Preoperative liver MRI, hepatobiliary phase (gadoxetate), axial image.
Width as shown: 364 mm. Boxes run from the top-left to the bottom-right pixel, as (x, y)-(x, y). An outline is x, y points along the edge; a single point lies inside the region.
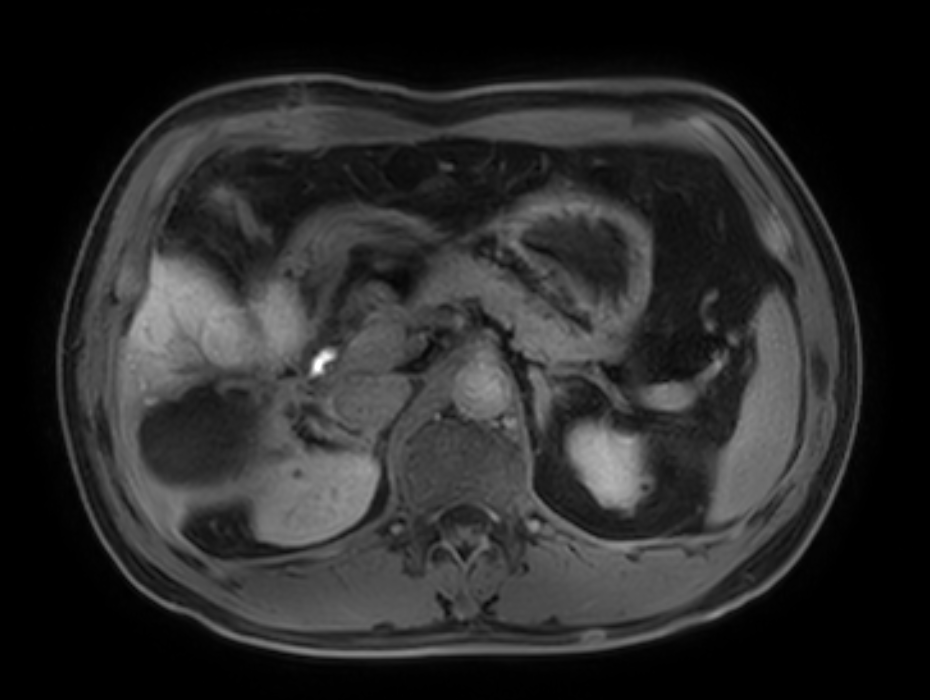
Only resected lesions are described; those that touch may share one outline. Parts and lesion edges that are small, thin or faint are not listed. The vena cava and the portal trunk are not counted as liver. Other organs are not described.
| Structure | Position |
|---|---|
| liver | (121, 252)-(305, 498) |
| spleen | outline (773, 290) (784, 294) (797, 337) (799, 398) (790, 444) (774, 481) (743, 512) (712, 527) (706, 517) (719, 458) (737, 425) (744, 385) (755, 373) (755, 315) |
| right paraspinal muscle group | (240, 537)-(459, 625) |
| left paraspinal muscle group | (475, 537)-(711, 620) |
| lesion | (138, 385)-(260, 491); longest diameter 50 mm here; hypointense relative to the liver |